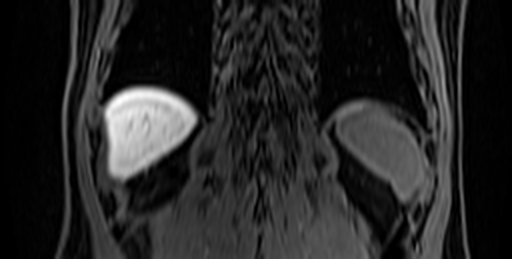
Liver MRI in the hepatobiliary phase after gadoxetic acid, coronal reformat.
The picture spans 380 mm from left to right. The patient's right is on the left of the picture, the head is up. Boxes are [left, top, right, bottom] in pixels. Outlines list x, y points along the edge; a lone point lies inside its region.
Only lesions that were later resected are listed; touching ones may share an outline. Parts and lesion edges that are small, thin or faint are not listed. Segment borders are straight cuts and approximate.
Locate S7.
[106, 89, 195, 121].
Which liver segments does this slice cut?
S6 and S7.
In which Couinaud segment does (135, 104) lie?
S7.
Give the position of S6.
[108, 121, 193, 177].